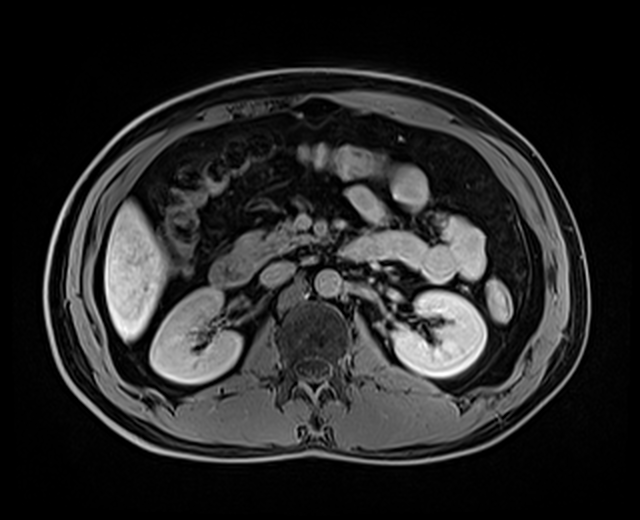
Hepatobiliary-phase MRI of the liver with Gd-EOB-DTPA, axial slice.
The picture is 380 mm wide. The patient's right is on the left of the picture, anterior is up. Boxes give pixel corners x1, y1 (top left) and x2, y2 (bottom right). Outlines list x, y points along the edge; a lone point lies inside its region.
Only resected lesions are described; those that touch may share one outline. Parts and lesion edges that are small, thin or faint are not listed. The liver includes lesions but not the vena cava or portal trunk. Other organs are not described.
The liver lies at outline 124,204 133,204 139,210 163,258 163,279 153,309 141,331 127,339 120,335 106,299 106,250 114,220. The right paraspinal muscle group (erector spinae) lies at outline 256,388 273,390 273,405 278,410 288,400 303,400 309,406 309,421 297,428 297,441 232,443 200,439 178,431 156,413 160,406 173,414 186,404 223,400. The left paraspinal muscle group (erector spinae) is seen at outline 366,382 384,392 415,392 451,400 463,416 463,423 453,433 429,441 389,447 340,445 322,417 322,408 326,402 337,400 344,410 349,410 352,400 348,397 348,386 361,388.
This slice passes through no resected lesion.